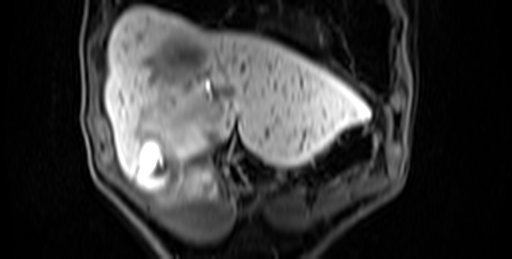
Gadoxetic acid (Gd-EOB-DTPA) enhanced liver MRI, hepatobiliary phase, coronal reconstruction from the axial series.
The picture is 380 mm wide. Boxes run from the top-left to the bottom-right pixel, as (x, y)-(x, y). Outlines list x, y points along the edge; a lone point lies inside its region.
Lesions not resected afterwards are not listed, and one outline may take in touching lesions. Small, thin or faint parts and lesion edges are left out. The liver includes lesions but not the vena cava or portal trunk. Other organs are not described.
The liver lies at outline (137, 4) (156, 4) (208, 32) (276, 40) (329, 69) (373, 112) (365, 124) (338, 133) (334, 145) (312, 161) (299, 161) (296, 169) (265, 165) (246, 148) (234, 125) (232, 133) (202, 137) (203, 144) (186, 161) (175, 149) (146, 145) (149, 152) (143, 154) (139, 176) (129, 177) (118, 164) (110, 132) (104, 45) (112, 25). The liver lesion lies at outline (171, 40) (190, 40) (193, 45) (199, 45) (203, 53) (207, 53) (207, 63) (200, 76) (159, 76) (153, 68) (144, 63) (152, 61) (160, 49), measuring 47 mm on this slice, hypointense to the surrounding liver.